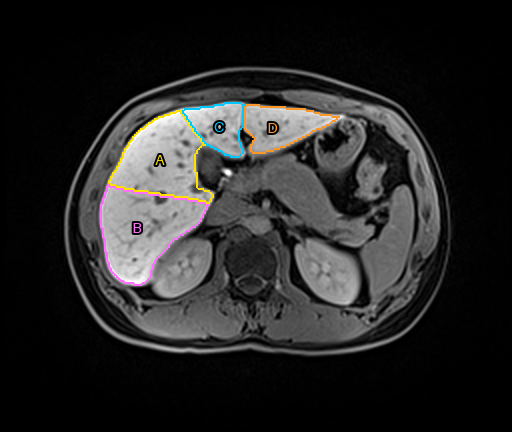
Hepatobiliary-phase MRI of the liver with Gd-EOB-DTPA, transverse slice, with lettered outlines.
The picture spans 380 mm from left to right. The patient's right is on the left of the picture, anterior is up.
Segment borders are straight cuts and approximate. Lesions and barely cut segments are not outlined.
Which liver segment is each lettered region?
A: Couinaud segment V
B: Couinaud segment VI
C: Couinaud segment IV
D: Couinaud segment III